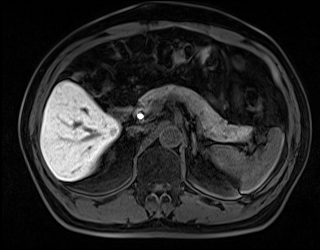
Liver MRI in the hepatobiliary phase after gadoxetic acid, transverse slice.
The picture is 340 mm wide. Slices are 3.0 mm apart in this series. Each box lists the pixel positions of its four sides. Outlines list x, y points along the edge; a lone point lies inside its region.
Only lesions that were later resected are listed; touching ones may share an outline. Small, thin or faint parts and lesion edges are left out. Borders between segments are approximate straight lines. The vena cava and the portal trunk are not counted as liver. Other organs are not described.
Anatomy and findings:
- Liver: left=40, top=81, right=120, bottom=181
- Spleen: outline (274, 128) (280, 131) (284, 139) (272, 169) (250, 191) (244, 191) (237, 177) (225, 172) (213, 162) (213, 158) (210, 156) (211, 147) (213, 145) (228, 146) (244, 156) (253, 156) (257, 151) (264, 148) (268, 142) (268, 132)
- Paraspinal musculature: box left=76, top=193, right=147, bottom=223 and point (151, 206) and box left=162, top=193, right=243, bottom=224
No lesion that was later resected is cut by this slice.